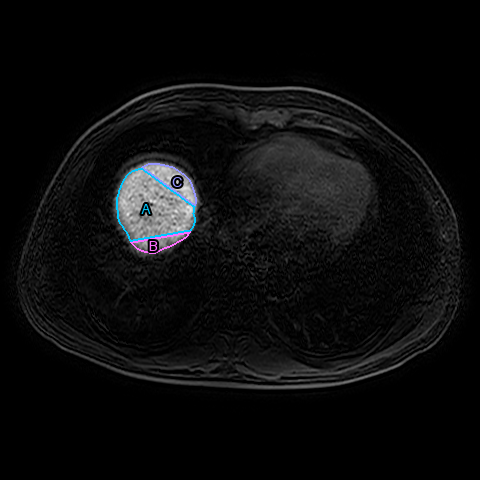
Preoperative liver MRI, hepatobiliary phase (gadoxetate), transverse slice, with regions outlined and lettered.
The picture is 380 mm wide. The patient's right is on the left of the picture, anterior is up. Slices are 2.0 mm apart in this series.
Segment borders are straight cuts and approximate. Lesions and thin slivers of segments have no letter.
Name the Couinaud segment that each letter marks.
A: segment VIII
B: segment VII
C: segment IV